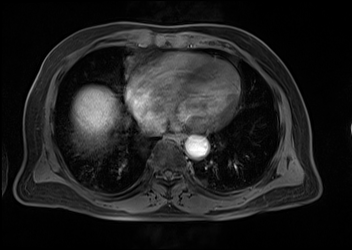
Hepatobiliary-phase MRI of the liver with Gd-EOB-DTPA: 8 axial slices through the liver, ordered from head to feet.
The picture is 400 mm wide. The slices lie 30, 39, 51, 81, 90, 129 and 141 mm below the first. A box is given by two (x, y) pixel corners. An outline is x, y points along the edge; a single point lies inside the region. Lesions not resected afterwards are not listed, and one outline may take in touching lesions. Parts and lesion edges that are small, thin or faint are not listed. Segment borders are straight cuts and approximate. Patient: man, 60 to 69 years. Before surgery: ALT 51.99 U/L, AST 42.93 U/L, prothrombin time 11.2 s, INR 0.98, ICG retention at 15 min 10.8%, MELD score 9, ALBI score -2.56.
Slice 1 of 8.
Shows segments IV and VIII.
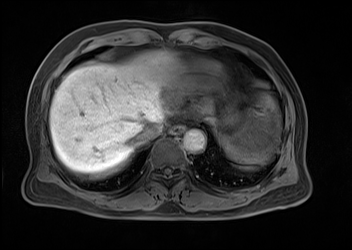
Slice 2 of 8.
Shows segments II, IV, VII and VIII. Focal liver lesion at (159, 86)-(185, 112), lying in segment II, measuring 34 mm on this slice, hypointense to the surrounding liver.
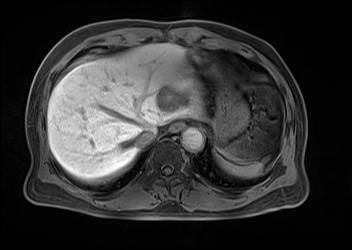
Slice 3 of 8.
Shows segments II, IV, VII and VIII. Focal liver lesion at (156, 85)-(189, 111), lying in segment II, longest diameter 40 mm here, hypointense to the surrounding liver.
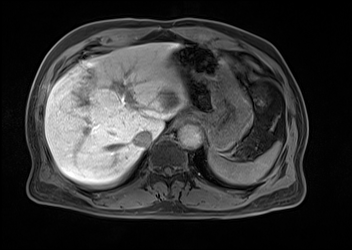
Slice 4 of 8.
Shows segments I, II, IV, VII and VIII. Focal liver lesion at (157, 87)-(179, 112), lying in segment II, longest diameter 30 mm here, darker than the surrounding parenchyma.
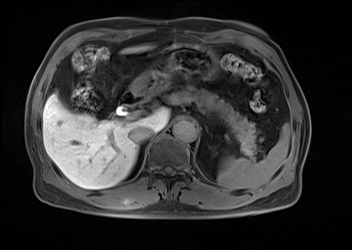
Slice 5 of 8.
Shows segments I, III, V and VI.
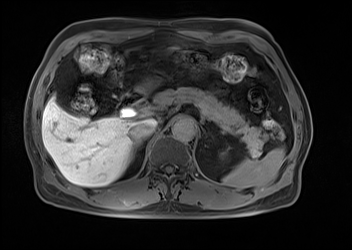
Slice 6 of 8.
Shows segments V and VI.
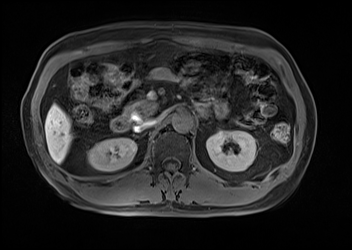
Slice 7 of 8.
Shows the liver.
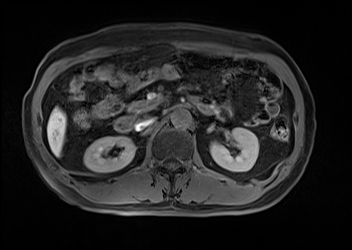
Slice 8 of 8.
Shows the liver.
Summary: focal liver lesion in segment II, up to 40 mm across; later resected. Pathology after resection: intrahepatic cholangiocarcinoma. Non-tumoral liver on pathology: fibrosis or cirrhosis.
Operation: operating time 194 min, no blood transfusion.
No post-hepatectomy liver failure of grade B or C was recorded.